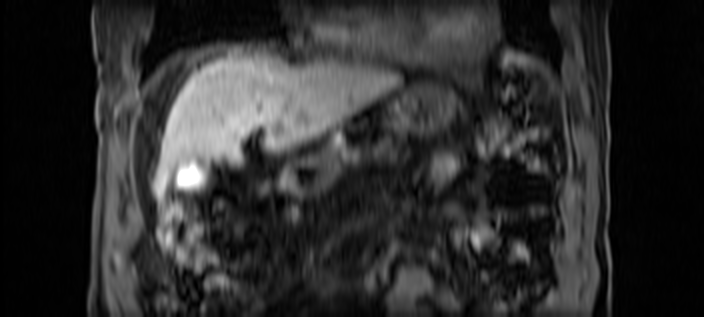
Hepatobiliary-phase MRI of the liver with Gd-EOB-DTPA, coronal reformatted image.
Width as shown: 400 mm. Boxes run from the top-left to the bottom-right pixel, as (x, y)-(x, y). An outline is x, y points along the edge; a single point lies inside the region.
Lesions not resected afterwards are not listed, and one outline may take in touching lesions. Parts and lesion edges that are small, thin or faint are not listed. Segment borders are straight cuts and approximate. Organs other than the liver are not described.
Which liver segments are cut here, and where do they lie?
S2 occupies outline (325, 63) (372, 63) (375, 69) (390, 69) (397, 75) (397, 83) (358, 110) (298, 110) (324, 88). S3 is seen at outline (293, 111) (353, 111) (353, 114) (343, 115) (334, 126) (319, 131) (316, 136) (307, 136) (304, 142) (271, 152) (266, 146) (270, 128) (276, 127). S4 lies at outline (229, 53) (262, 53) (293, 69) (322, 63) (323, 88) (268, 131) (257, 126) (245, 136) (242, 168) (229, 168) (226, 157) (220, 163) (212, 157) (181, 157) (173, 163) (164, 157) (162, 144) (180, 91) (205, 63) (217, 63). S5: (154, 153)-(173, 194).